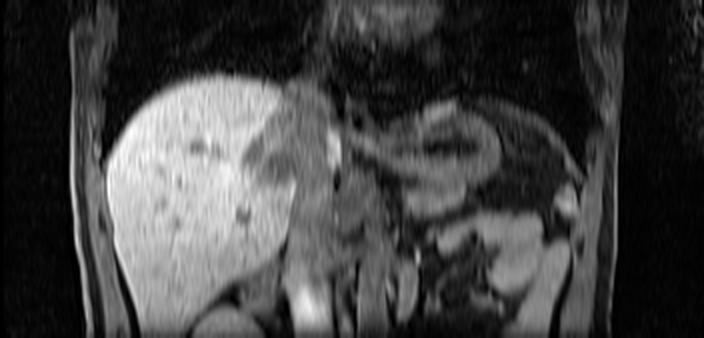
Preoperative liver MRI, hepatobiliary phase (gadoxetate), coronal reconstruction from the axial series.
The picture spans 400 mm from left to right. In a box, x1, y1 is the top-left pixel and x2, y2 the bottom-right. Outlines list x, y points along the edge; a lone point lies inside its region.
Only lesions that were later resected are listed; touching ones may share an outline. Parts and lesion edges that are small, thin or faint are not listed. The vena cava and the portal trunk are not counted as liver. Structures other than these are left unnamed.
The liver occupies box x1=108 y1=74 x2=315 y2=337 and box x1=326 y1=127 x2=341 y2=168 and point (436, 113). The focal liver lesion occupies x1=252 y1=143 x2=315 y2=194, measuring 40 mm on this slice, hypointense relative to the liver.